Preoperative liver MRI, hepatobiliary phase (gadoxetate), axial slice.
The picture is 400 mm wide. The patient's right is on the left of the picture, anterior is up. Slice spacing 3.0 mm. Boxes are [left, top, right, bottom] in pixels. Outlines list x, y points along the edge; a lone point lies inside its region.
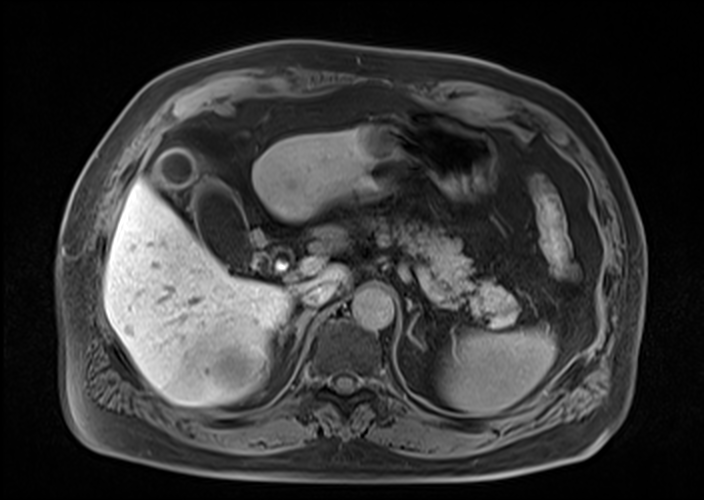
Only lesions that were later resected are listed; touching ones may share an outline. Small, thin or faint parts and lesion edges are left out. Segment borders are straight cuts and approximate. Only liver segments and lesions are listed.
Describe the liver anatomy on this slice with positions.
Segment I lies at (333, 273). Segment III lies at outline 368,122 381,124 387,130 393,140 393,151 407,164 409,189 403,195 378,195 369,189 360,189 334,199 305,221 280,221 272,215 250,181 256,160 270,146 296,134 343,132. Segment V lies at outline 138,172 185,220 228,274 275,284 291,294 291,305 104,305 102,286 106,256. Segment VI lies at outline 106,306 289,306 289,313 271,336 267,377 255,397 233,405 182,407 174,405 152,387 134,367 128,350 106,317. The liver lesion lies at [358, 124, 405, 191], lying in segment III, longest diameter 42 mm here, darker than the surrounding parenchyma.